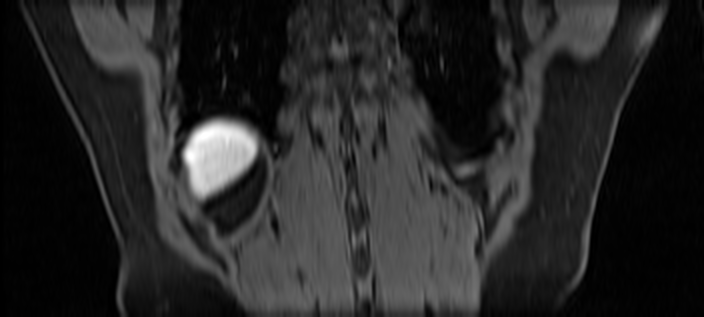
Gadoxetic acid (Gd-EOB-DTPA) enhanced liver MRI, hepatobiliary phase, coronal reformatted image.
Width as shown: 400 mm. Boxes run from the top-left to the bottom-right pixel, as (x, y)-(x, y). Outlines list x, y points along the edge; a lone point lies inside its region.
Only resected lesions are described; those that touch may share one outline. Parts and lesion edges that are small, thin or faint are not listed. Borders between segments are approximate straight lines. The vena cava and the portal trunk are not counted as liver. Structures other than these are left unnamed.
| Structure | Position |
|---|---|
| liver | (186, 122)-(255, 194) |
No lesion that was later resected is cut by this slice.